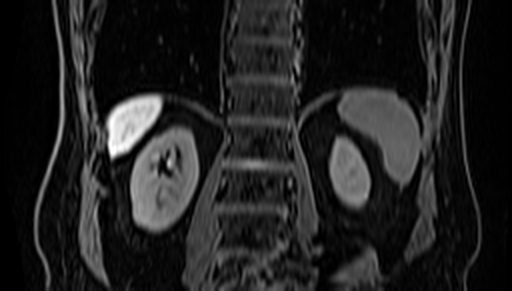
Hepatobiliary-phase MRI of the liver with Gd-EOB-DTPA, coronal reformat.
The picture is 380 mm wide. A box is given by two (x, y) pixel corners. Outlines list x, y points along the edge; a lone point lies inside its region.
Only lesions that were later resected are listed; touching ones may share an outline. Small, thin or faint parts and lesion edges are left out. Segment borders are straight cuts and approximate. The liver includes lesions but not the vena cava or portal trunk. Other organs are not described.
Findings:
- Liver: (108, 97)-(161, 156)
- Spleen: outline (355, 89) (388, 89) (411, 110) (419, 148) (413, 154) (413, 176) (406, 185) (390, 176) (380, 142) (342, 120) (338, 106) (344, 94)